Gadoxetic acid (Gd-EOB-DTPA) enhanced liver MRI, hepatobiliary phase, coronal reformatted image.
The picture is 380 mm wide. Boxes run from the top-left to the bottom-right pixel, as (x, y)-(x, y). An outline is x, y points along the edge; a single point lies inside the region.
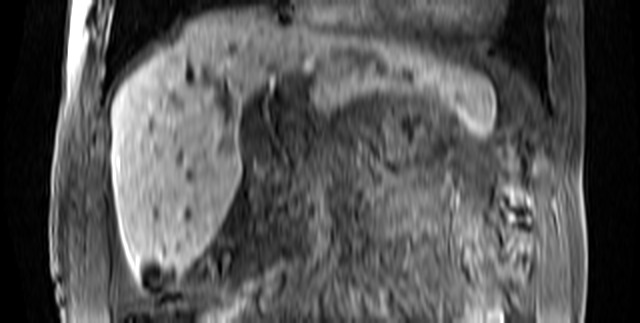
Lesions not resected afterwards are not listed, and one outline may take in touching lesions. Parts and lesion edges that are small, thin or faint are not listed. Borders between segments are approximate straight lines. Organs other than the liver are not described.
S2: (316, 30)-(489, 80). S3 occupies outline (320, 81) (489, 81) (493, 119) (488, 130) (471, 130) (456, 107) (436, 90) (359, 90) (342, 105) (331, 105) (325, 110) (312, 99) (312, 92). S4 occupies (260, 10)-(317, 80). S5 lies at (112, 106)-(239, 292). S8 is seen at (114, 6)-(261, 105).